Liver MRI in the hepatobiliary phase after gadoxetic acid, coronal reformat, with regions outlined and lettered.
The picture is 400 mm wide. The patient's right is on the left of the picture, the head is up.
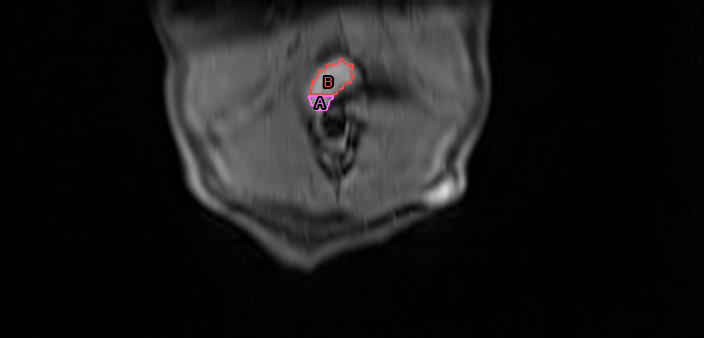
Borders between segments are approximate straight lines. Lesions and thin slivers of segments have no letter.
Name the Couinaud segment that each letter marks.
A: segment III
B: segment II